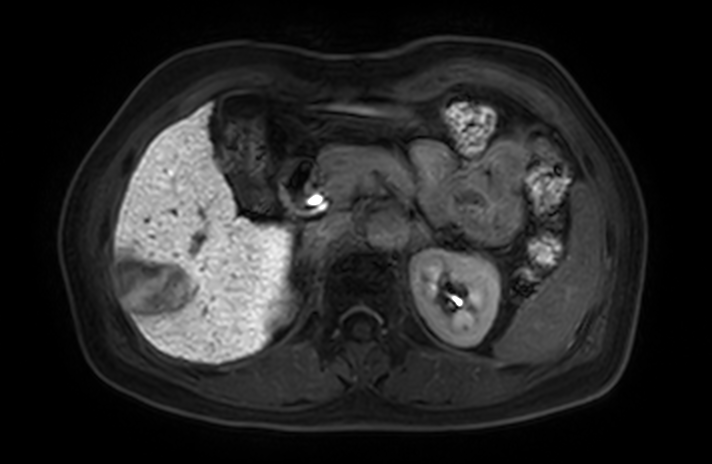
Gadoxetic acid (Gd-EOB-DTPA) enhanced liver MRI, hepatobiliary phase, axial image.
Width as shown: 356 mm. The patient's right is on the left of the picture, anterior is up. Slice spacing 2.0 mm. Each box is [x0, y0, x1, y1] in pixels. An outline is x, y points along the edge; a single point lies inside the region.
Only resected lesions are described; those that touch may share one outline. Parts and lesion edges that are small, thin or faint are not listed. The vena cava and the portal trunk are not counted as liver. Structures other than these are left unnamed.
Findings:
- Liver: [116, 108, 287, 363]
- Spleen: outline 574,188 589,188 595,196 595,293 591,294 583,317 555,351 544,353 541,359 500,357 496,346 518,308 531,300 566,263 568,240 572,239
- Right back muscle group (paraspinal): [214, 348, 353, 403]
- Left back muscle group (paraspinal): [374, 354, 521, 401]
- Liver lesion: [116, 260, 191, 315]; 40 mm across on this slice; hypointense to the surrounding liver